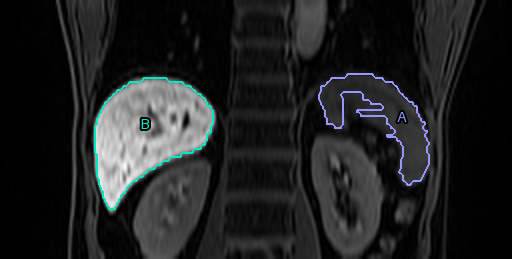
Preoperative liver MRI, hepatobiliary phase (gadoxetate), coronal reformat, with regions outlined and lettered.
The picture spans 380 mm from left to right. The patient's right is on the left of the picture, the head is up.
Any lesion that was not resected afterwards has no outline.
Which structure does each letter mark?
A: spleen
B: liver